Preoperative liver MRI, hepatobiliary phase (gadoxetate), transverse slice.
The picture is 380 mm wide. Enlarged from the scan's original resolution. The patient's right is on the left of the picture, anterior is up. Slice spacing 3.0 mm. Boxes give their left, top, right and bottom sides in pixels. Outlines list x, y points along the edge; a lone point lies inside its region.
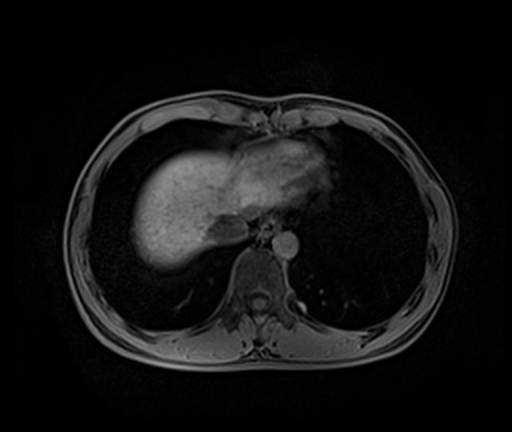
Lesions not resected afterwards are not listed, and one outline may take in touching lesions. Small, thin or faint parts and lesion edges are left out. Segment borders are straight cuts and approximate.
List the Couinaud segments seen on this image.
S2, S4, S7 and S8.
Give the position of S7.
Outline (172, 232) (205, 232) (205, 243) (173, 263) (158, 263) (142, 253) (138, 241) (140, 234).
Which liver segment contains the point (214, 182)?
S4.
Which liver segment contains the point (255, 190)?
S2.
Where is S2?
Outline (234, 162) (241, 162) (252, 172) (275, 184) (281, 194) (281, 199) (271, 205) (246, 205) (242, 207) (240, 205) (240, 174) (238, 173) (238, 166).
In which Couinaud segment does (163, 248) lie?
S7.